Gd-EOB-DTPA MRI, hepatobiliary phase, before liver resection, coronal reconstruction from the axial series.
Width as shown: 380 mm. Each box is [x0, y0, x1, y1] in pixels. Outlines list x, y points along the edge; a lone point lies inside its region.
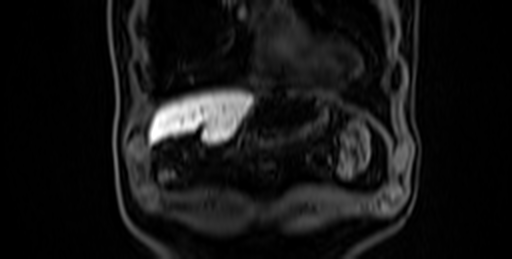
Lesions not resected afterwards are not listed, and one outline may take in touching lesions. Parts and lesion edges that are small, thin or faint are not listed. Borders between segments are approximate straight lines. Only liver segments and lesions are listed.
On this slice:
- Segment II (left lateral section, superior): outline 223,89 238,89 241,93 248,93 251,104 210,104 212,93 220,93
- Segment III (left lateral section, inferior): outline 209,105 247,106 247,112 243,114 235,132 230,137 226,137 224,141 205,141 202,136 204,132 202,122
- Segment IV (left medial section): outline 201,93 211,93 211,99 197,128 191,128 188,133 172,133 170,137 150,140 150,126 163,105 171,105 173,101 180,101 183,97 198,97
No resected lesion lies on this slice.